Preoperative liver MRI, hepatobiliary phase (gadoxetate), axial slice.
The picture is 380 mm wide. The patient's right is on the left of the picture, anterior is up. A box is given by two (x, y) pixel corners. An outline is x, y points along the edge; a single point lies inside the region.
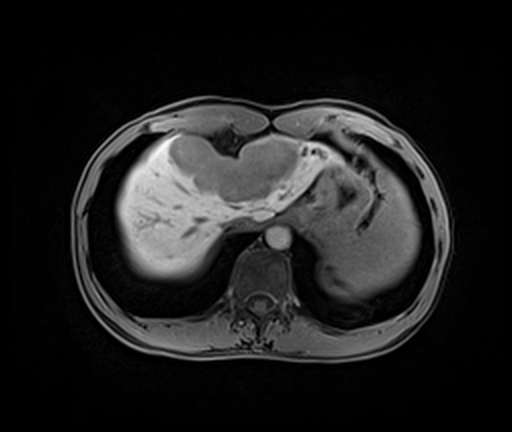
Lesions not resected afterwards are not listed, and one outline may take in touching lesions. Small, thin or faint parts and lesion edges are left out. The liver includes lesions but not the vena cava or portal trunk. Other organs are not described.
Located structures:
- Liver: (118, 136)-(337, 275)
- Spleen: outline (378, 170) (389, 172) (409, 194) (409, 205) (417, 220) (417, 251) (405, 269) (396, 275) (391, 283) (377, 291) (356, 293) (338, 277) (334, 258) (346, 248) (357, 244) (366, 235) (366, 230) (380, 207) (382, 197) (376, 183)
- Focal liver lesion: (170, 136)-(299, 201); longest diameter 97 mm here; darker than the surrounding parenchyma